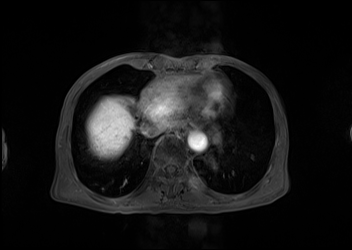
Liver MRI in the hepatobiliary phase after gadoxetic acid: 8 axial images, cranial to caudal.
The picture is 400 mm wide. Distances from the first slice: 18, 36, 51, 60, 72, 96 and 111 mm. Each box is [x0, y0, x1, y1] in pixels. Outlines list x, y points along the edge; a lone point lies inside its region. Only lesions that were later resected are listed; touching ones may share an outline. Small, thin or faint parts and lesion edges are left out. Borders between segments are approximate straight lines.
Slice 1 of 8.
Shows S7 and S8.
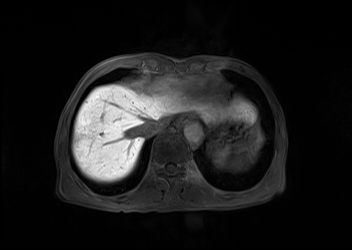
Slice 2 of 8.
Shows S2, S4, S7 and S8.
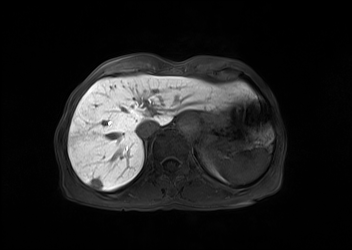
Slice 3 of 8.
Shows S1, S2, S4, S7 and S8. Focal liver lesion at [90, 177, 102, 187], lying in S7, 16 mm across on this slice, darker than the surrounding parenchyma.
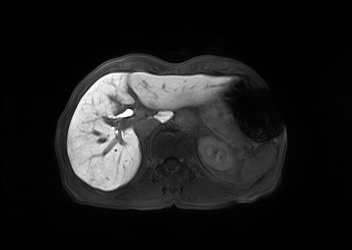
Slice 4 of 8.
Shows S1, S3, S4, S5 and S6.
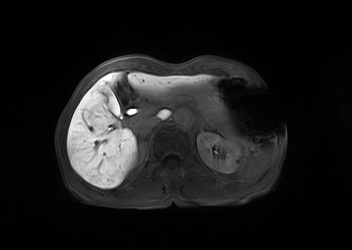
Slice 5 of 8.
Shows S1, S3, S4, S5 and S6.
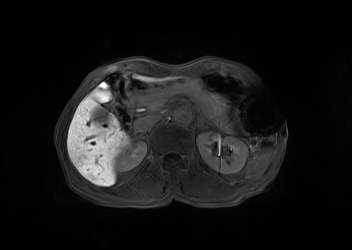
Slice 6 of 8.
Shows S3, S5 and S6.
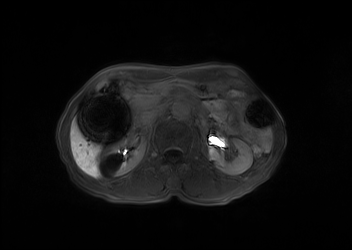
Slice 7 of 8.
Shows the liver.
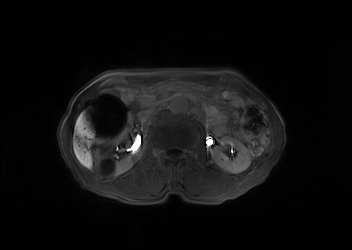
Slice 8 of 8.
Shows the liver.
Impression: focal liver lesion in S7, up to 17 mm across; later resected.